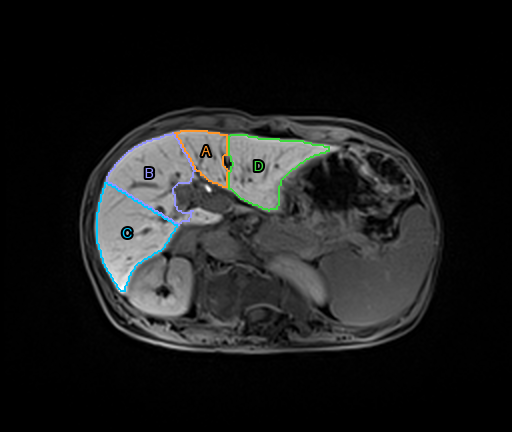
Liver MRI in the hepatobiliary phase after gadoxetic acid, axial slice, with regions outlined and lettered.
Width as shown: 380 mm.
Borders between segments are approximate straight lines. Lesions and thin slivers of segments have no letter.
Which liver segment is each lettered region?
A: S4
B: S5
C: S6
D: S3